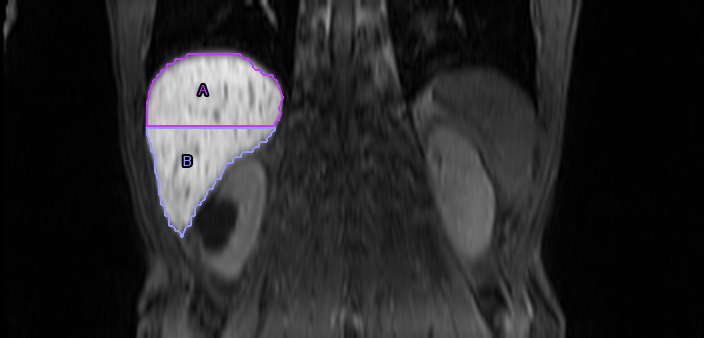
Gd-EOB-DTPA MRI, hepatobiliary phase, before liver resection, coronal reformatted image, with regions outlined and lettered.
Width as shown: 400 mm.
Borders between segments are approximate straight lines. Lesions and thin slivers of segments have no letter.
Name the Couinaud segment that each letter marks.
A: Couinaud segment VII
B: Couinaud segment VI